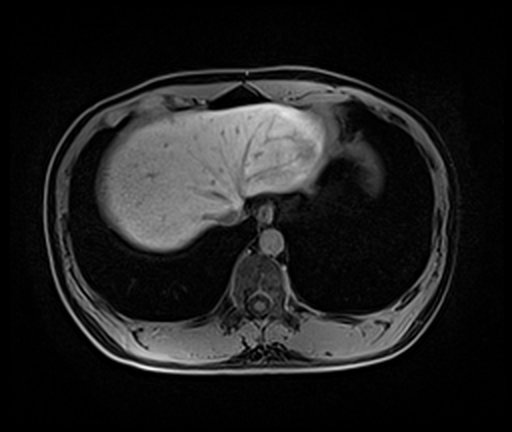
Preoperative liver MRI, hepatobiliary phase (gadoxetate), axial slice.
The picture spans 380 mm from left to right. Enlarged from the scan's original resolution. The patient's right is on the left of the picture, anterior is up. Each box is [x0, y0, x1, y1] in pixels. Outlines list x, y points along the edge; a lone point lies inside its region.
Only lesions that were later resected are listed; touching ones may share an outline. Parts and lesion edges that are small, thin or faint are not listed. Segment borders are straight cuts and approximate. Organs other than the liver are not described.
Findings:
- Couinaud segment II: outline 254,104 287,106 319,120 323,128 321,151 313,175 303,185 285,191 260,191 240,197 238,170 226,110
- Couinaud segment IV: outline 216,110 227,112 231,149 237,170 239,197 231,203 181,167 146,149 130,135 138,128 180,112
- Couinaud segment VII: outline 140,218 213,219 209,225 206,225 203,229 200,229 185,243 182,243 177,247 170,247 169,249 154,249 153,247 146,247 145,245 130,239 114,221 139,220
- Couinaud segment VIII: outline 126,136 131,136 146,150 181,168 231,205 215,217 112,219 104,203 104,178 112,152
No resected lesion lies on this slice.